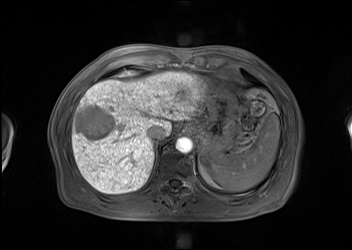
Gadoxetic acid (Gd-EOB-DTPA) enhanced liver MRI, hepatobiliary phase, axial slice.
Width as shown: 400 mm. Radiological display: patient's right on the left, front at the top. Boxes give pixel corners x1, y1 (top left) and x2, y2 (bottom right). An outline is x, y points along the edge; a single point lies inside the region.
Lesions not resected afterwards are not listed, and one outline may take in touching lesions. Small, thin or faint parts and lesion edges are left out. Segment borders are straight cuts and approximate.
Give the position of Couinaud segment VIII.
Outline 91,87 96,88 147,118 152,122 152,124 144,133 76,158 72,145 74,118 81,100.
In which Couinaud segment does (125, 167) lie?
Couinaud segment VII.
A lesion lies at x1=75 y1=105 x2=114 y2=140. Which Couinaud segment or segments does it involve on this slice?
Couinaud segment VIII.
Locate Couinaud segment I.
Outline 158,119 164,119 166,121 170,121 170,122 171,123 171,129 170,130 170,132 168,134 166,134 164,129 161,126 160,126 157,124 153,124 153,121 157,120.
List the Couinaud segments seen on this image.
Couinaud segments I, II, IV, VII and VIII.
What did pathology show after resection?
Hepatocellular carcinoma.